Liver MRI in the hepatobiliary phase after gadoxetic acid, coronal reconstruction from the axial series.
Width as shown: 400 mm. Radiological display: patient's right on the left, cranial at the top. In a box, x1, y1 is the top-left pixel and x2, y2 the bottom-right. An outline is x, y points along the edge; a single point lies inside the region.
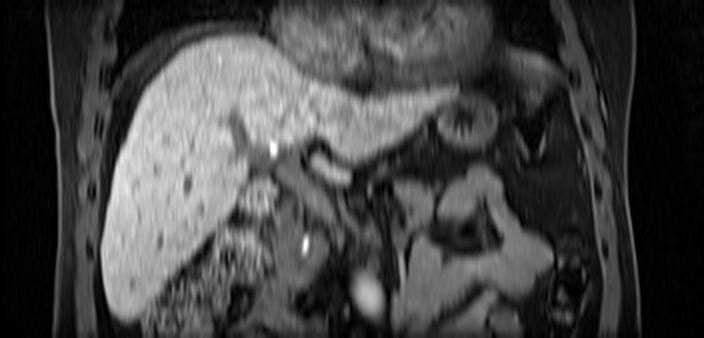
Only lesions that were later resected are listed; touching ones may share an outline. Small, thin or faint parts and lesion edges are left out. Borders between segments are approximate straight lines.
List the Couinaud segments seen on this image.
Segments I, II, III, IV, V and VIII.
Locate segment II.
x1=312 y1=85 x2=459 y2=116.
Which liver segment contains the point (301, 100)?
Segment IV.